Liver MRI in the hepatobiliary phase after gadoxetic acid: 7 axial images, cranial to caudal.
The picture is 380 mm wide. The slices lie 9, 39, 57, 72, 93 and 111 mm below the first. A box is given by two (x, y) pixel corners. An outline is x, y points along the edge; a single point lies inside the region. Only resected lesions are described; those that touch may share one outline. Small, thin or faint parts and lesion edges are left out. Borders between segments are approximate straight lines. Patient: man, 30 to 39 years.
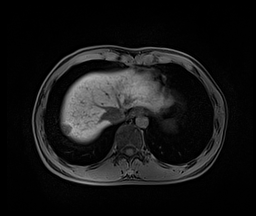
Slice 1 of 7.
Cuts segments II, IV, VII and VIII. Hepatic lesion at (62, 124)-(72, 134), lying in segment VII, measuring 17 mm on this slice, hypointense relative to the liver.
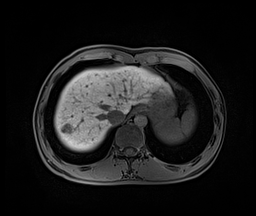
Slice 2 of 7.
Cuts segments I, II, IV, VII and VIII. Hepatic lesion at (61, 123)-(73, 133), lying in segment VII, 21 mm across on this slice, darker than the surrounding parenchyma.
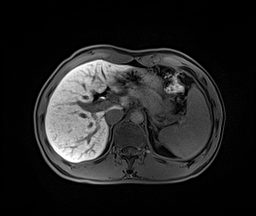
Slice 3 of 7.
Cuts segments I, III, IV, V and VI.
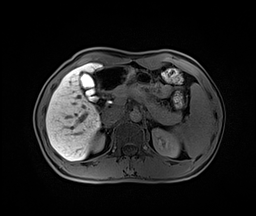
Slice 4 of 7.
Cuts segments IV, V and VI.
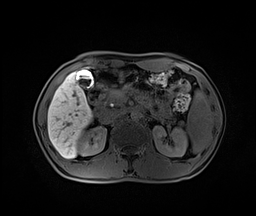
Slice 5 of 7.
Cuts segments V and VI.
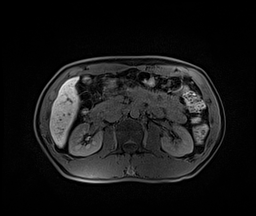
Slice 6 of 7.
Cuts segments V and VI.
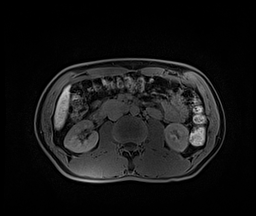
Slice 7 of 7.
Cuts the liver.
Summary: hepatic lesion in segment VII, up to 21 mm across; later resected. Histology of the resected specimen: hepatocellular carcinoma. Non-tumoral liver on pathology: fibrosis or cirrhosis.